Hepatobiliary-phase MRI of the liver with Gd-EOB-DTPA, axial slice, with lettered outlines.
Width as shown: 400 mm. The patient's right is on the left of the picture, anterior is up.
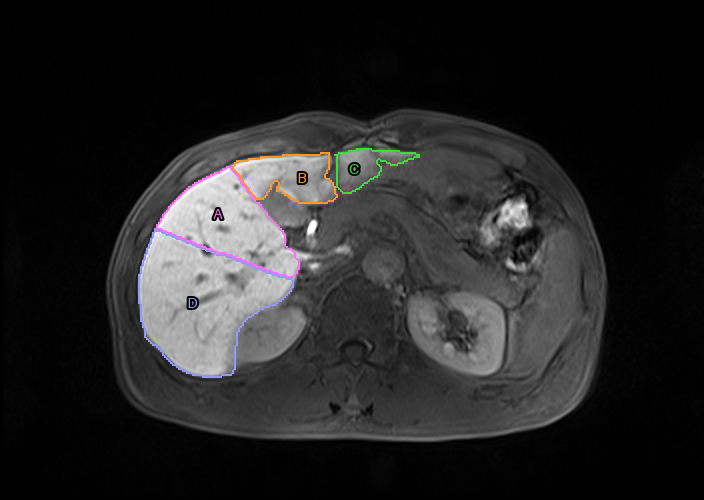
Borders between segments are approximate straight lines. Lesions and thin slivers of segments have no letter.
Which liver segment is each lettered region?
A: segment V (right anterior section, inferior)
B: segment IV (left medial section)
C: segment III (left lateral section, inferior)
D: segment VI (right posterior section, inferior)